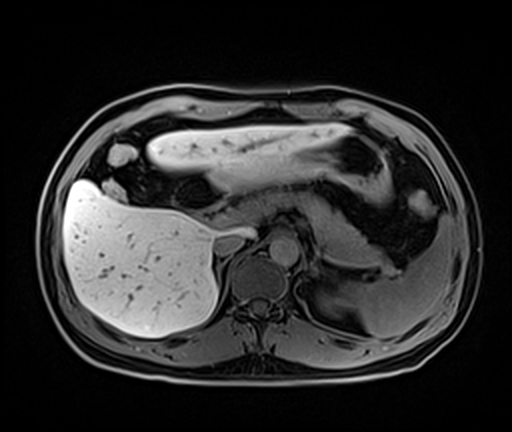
Preoperative liver MRI, hepatobiliary phase (gadoxetate), transverse slice.
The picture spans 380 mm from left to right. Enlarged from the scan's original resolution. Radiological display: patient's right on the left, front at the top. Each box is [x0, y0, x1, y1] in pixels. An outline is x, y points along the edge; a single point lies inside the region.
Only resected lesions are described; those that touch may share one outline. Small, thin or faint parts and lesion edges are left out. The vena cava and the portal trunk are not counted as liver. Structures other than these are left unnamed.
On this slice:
- Liver: [62, 182, 217, 335] and [146, 122, 355, 173] and [222, 224, 257, 237]
- Spleen: outline 442,216 451,218 451,231 447,285 441,299 425,315 393,335 370,333 358,313 354,286 379,284 403,276 416,260 430,249 438,220
This slice passes through no resected lesion.